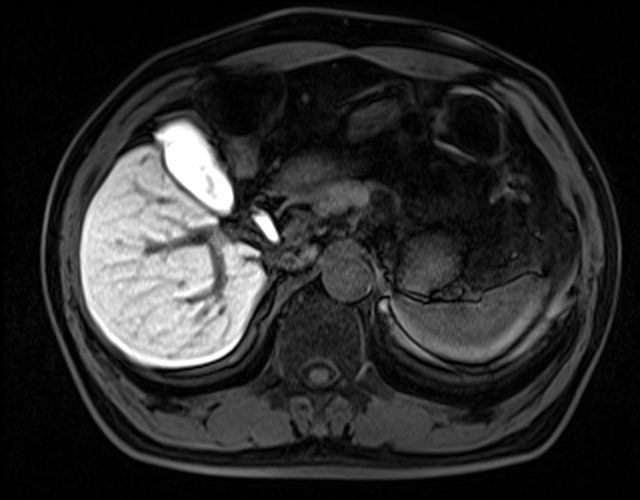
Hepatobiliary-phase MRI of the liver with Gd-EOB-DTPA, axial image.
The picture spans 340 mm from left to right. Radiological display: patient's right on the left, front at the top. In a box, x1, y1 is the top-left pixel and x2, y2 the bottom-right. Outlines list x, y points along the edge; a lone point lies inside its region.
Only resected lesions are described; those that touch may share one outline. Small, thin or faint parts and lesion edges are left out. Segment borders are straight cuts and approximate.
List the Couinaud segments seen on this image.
Segments V and VI.
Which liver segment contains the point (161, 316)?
Segment VI.
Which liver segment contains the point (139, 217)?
Segment V.